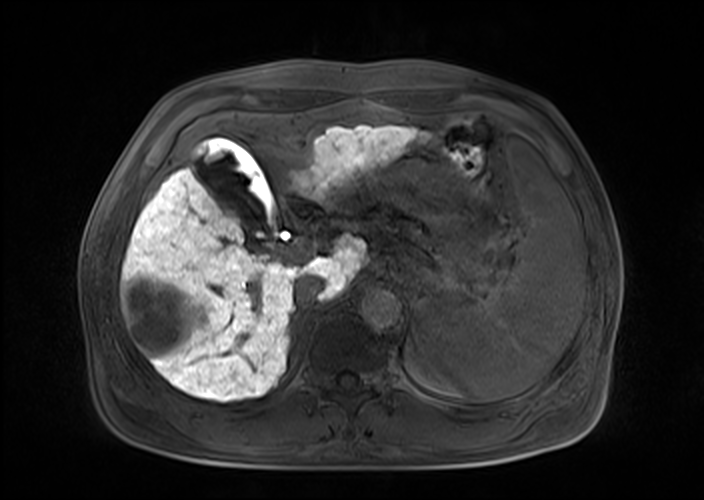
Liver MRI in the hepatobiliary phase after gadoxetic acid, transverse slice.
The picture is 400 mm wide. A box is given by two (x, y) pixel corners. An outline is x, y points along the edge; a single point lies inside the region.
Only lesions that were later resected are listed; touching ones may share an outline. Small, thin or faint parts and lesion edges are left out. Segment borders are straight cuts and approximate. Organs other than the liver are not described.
Segment I lies at outline (342, 234) (351, 234) (365, 242) (367, 261) (333, 299) (318, 301) (316, 294) (326, 287) (326, 282) (315, 273) (302, 275) (300, 270) (318, 256) (333, 254) (336, 251) (334, 242). Segment III occupies outline (356, 122) (365, 122) (370, 126) (417, 126) (419, 135) (414, 137) (405, 146) (405, 151) (395, 159) (350, 175) (347, 183) (335, 195) (322, 197) (316, 176) (312, 173) (312, 142) (316, 136) (323, 136) (326, 128) (349, 126). Segment IV lies at outline (304, 168) (311, 168) (311, 173) (315, 176) (315, 183) (319, 186) (319, 195) (317, 197) (310, 197) (298, 191) (292, 185) (292, 180) (288, 174). Segment V: outline (186, 168) (215, 200) (217, 209) (239, 226) (241, 245) (250, 254) (266, 262) (277, 262) (293, 272) (291, 295) (122, 293) (122, 268) (140, 212) (174, 174). Segment VI occupies outline (122, 294) (291, 296) (295, 311) (287, 330) (289, 345) (285, 369) (265, 395) (253, 399) (218, 403) (188, 393) (170, 383) (138, 349) (128, 333). The liver lesion is seen at outline (134, 276) (157, 276) (166, 282) (175, 282) (207, 312) (205, 323) (163, 359) (148, 357) (128, 333) (122, 288), lying in segment VI, partly also segment V, measuring 52 mm on this slice, hypointense to the surrounding liver.